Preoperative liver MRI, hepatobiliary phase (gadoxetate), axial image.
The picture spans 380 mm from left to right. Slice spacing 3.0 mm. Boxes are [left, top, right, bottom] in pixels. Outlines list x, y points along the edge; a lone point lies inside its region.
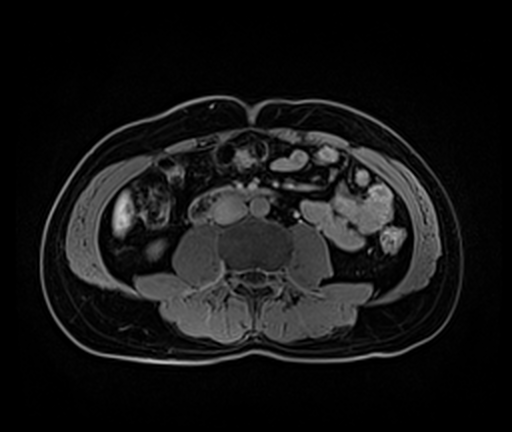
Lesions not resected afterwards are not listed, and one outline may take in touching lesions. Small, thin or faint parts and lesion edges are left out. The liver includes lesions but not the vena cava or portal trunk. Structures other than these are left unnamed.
The liver lies at outline 122,196 127,198 127,217 125,218 127,225 121,231 118,231 116,229 116,206.